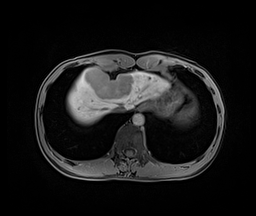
Liver MRI in the hepatobiliary phase after gadoxetic acid, axial slice.
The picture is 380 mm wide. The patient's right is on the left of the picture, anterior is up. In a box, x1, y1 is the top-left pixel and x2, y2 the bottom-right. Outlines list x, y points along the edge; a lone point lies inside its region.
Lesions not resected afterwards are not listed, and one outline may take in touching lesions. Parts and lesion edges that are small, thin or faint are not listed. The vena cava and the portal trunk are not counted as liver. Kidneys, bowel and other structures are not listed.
{"liver": "outline 90,68 98,69 105,73 108,75 108,78 111,81 115,80 119,74 144,72 155,75 166,81 168,83 168,87 158,96 145,99 135,104 130,109 127,109 124,106 123,102 118,102 116,106 111,108 94,121 83,123 78,121 70,112 68,95 77,80", "spleen": "outline 195,102 197,104 196,118 187,126 178,125 174,121 175,115 183,109 185,106", "focal liver lesion": "outline 90,68 94,68 108,75 109,81 115,80 119,74 130,74 133,79 133,82 131,84 131,90 124,97 99,97 85,79 85,71; 75 mm across on this slice; hypointense to the surrounding liver"}